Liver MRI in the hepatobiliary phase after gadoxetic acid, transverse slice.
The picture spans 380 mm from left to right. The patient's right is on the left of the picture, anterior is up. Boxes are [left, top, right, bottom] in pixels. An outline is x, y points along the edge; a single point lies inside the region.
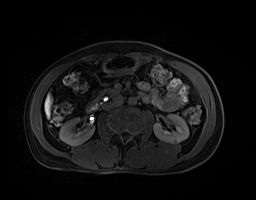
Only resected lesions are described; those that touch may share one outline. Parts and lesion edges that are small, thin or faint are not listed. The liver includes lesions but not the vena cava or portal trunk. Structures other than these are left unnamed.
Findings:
- Liver: [45, 95, 50, 114]
- Right paraspinal musculature: [71, 142, 120, 167]
- Left paraspinal musculature: [127, 145, 176, 169]